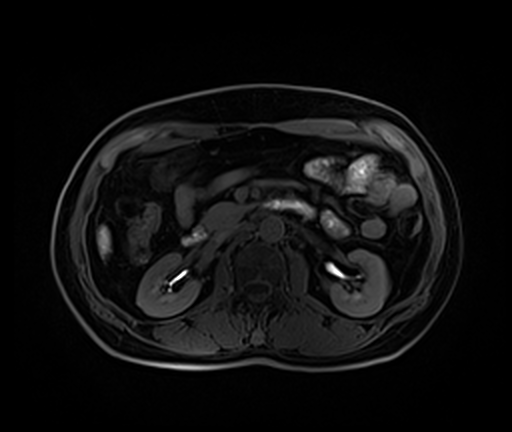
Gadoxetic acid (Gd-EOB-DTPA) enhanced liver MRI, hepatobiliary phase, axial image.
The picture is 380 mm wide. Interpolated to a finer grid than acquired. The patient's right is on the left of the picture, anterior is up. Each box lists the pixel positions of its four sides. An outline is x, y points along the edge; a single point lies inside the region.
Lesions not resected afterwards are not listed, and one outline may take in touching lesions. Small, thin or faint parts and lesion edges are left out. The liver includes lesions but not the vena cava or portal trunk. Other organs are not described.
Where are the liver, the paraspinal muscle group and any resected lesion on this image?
The liver lies at outline (102, 228) (105, 228) (105, 231) (107, 232) (107, 237) (109, 238) (109, 245) (107, 246) (107, 249) (105, 251) (102, 251) (102, 248) (100, 247) (100, 244) (98, 243) (98, 238) (100, 237) (100, 230). The right paraspinal muscle group lies at outline (226, 310) (232, 314) (249, 314) (255, 320) (255, 327) (241, 340) (241, 347) (224, 345) (217, 351) (196, 351) (160, 341) (154, 335) (154, 330) (160, 326) (180, 322) (191, 324) (194, 318) (202, 314). The left paraspinal muscle group occupies outline (306, 310) (323, 314) (328, 328) (333, 328) (334, 322) (338, 320) (347, 320) (363, 326) (365, 333) (356, 339) (351, 347) (348, 345) (337, 351) (308, 351) (303, 347) (280, 347) (270, 331) (272, 322) (286, 312) (289, 314).
This slice passes through no resected lesion.